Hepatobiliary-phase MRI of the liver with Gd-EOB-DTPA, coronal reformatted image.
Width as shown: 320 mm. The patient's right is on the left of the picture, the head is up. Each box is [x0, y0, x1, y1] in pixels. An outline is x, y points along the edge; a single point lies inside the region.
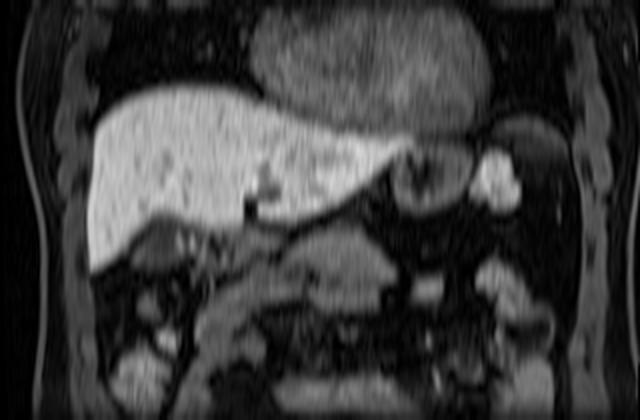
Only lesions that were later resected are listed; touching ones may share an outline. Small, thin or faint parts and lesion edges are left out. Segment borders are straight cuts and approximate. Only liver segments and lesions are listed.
{"segment II": "outline 295,119 302,119 305,126 326,126 329,133 408,133 411,145 404,153 393,153 376,174 371,174 360,188 353,188 350,195 280,195 274,183 286,173 286,162 294,145", "segment III": "outline 277,196 340,196 341,201 327,202 324,209 315,209 312,216 291,216 288,223 271,223 268,216 258,215 258,204 274,203", "segment IV": "outline 179,84 188,84 191,91 236,91 251,105 264,105 267,112 293,120 285,173 272,188 255,188 243,197 240,223 187,223 184,216 150,215 148,176 158,92 176,91", "segment V": "outline 88,210 149,210 149,215 106,265 91,265", "segment VIII": "outline 145,91 157,92 155,138 147,176 149,209 88,209 98,127 109,112 116,112 129,98 142,98"}